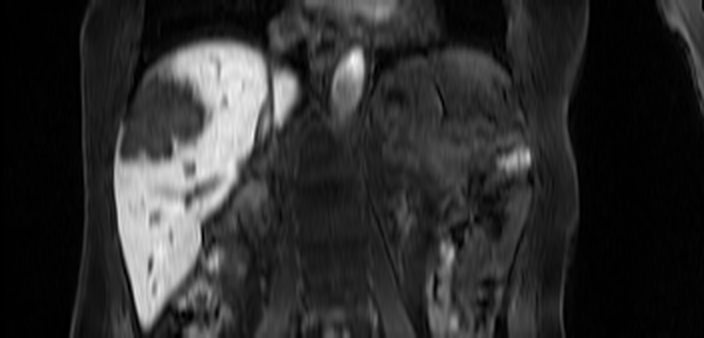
Preoperative liver MRI, hepatobiliary phase (gadoxetate), coronal reformat.
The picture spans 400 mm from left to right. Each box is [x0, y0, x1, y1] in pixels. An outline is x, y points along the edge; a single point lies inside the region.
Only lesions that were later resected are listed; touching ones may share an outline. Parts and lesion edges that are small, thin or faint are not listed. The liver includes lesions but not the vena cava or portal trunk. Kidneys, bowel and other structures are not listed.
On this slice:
- Liver: [114, 42, 269, 332] and [274, 69, 297, 126]
- Focal liver lesion: [118, 59, 209, 163]; longest diameter 63 mm here; hypointense to the surrounding liver